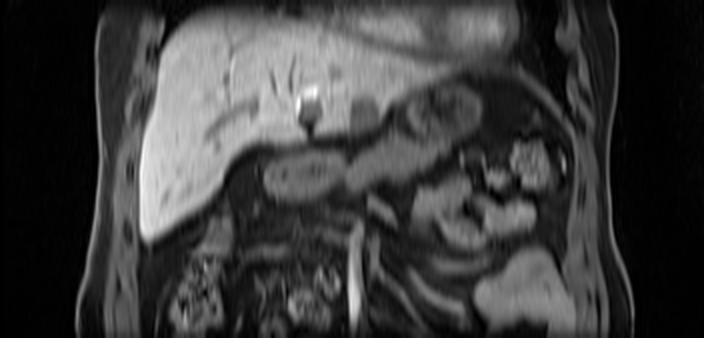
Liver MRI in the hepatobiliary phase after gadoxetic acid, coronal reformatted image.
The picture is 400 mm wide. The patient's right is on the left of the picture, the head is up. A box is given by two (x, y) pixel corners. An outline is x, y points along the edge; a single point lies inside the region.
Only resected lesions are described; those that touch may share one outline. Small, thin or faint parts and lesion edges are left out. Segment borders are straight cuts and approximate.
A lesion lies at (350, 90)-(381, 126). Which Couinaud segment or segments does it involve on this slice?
Segment II, extending into segment III.
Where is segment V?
(138, 143)-(243, 242).
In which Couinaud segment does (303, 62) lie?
Segment IV.
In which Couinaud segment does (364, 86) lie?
Segment II.
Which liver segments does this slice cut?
Segments II, III, IV, V and VIII.
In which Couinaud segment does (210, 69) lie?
Segment VIII.
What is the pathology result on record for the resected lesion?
Hepatic metastasis.